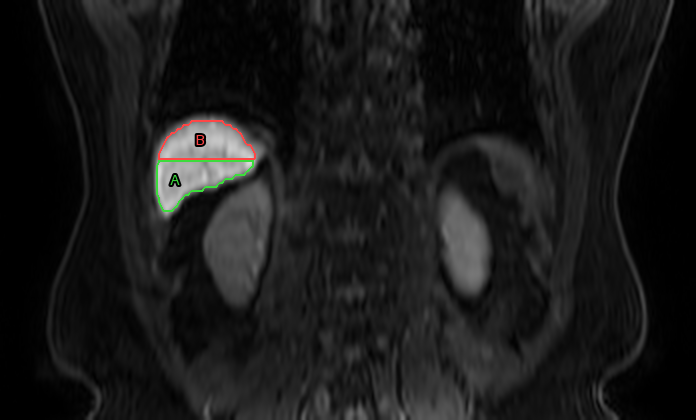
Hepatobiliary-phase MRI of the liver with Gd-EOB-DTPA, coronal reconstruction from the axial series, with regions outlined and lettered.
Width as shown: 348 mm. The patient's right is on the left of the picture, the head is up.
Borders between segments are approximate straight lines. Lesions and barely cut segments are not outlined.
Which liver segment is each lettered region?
A: Couinaud segment VI
B: Couinaud segment VII